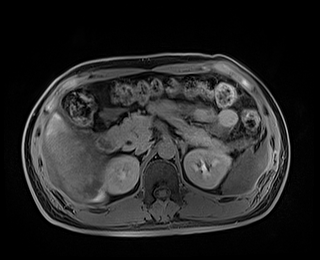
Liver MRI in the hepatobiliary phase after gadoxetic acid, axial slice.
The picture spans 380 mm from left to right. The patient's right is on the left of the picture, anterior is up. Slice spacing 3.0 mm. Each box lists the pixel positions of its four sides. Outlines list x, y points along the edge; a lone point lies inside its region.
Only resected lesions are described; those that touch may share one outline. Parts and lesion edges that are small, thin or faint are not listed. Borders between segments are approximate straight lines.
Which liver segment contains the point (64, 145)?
Segment 5.
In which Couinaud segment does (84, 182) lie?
Segment 6.
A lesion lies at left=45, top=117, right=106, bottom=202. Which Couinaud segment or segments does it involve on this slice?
Segments 5 and 6.
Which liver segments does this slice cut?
Segments 5 and 6.
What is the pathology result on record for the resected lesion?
Hepatocellular carcinoma.